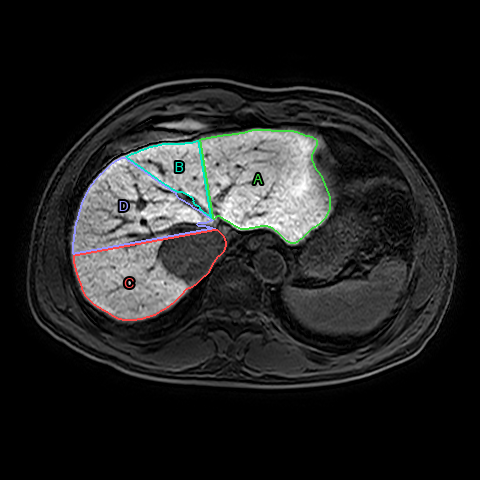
Liver MRI in the hepatobiliary phase after gadoxetic acid, axial slice, with lettered outlines.
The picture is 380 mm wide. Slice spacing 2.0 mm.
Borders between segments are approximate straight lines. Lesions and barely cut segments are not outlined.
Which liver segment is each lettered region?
A: segment II
B: segment IV
C: segment VII
D: segment VIII